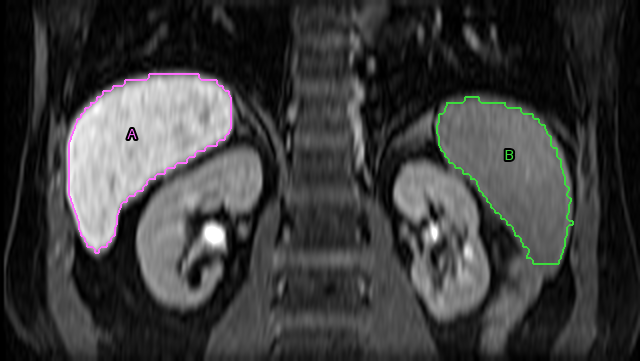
Liver MRI in the hepatobiliary phase after gadoxetic acid, coronal reformatted image, with lettered outlines.
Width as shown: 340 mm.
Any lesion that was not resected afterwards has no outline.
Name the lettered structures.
A: liver
B: spleen